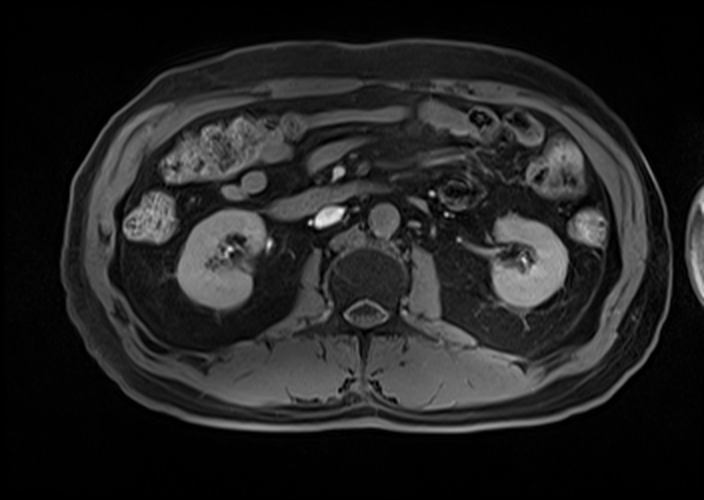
Hepatobiliary-phase MRI of the liver with Gd-EOB-DTPA, axial image.
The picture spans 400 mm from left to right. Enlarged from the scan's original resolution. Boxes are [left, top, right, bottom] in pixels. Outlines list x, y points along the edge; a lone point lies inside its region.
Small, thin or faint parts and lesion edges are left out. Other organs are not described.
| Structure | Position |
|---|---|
| right paraspinal muscle group (erector spinae) | [210, 338, 357, 401] |
| left paraspinal muscle group (erector spinae) | [370, 340, 525, 407] |